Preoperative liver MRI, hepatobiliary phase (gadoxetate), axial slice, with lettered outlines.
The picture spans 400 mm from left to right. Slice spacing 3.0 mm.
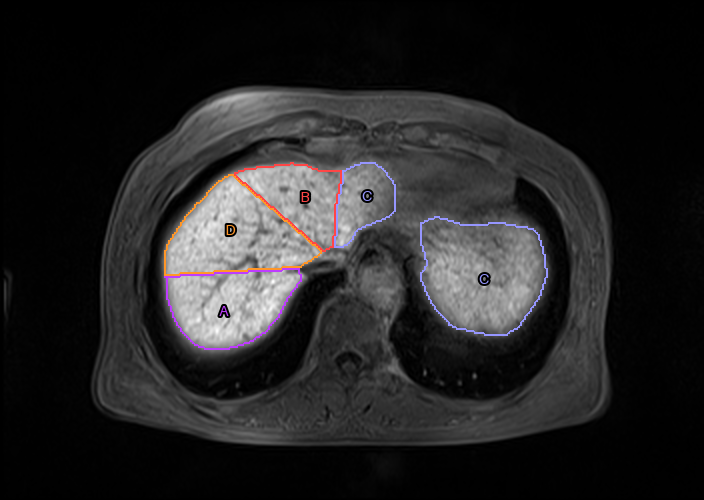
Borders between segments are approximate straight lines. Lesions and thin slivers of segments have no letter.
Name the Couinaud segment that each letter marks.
A: segment 7
B: segment 4
C: segment 2
D: segment 8